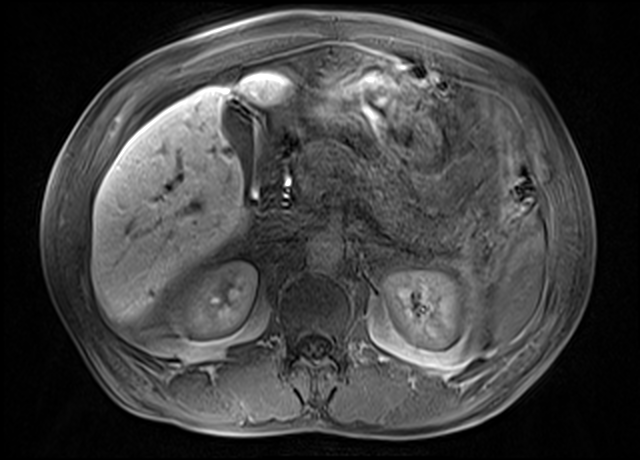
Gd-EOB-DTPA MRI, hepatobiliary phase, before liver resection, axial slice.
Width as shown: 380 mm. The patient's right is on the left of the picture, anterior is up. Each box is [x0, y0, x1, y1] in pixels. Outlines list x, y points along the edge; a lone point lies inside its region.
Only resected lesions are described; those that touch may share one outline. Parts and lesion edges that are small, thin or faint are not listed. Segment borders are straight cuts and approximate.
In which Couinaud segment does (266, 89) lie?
Segment IV (left medial section).
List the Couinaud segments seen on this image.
Segments IV, V and VI.
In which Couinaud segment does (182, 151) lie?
Segment V (right anterior section, inferior).
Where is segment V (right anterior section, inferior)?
Outline 204,88 219,88 223,94 221,135 235,154 241,180 237,211 106,175 122,148 138,130 166,108.
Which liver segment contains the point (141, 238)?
Segment VI (right posterior section, inferior).